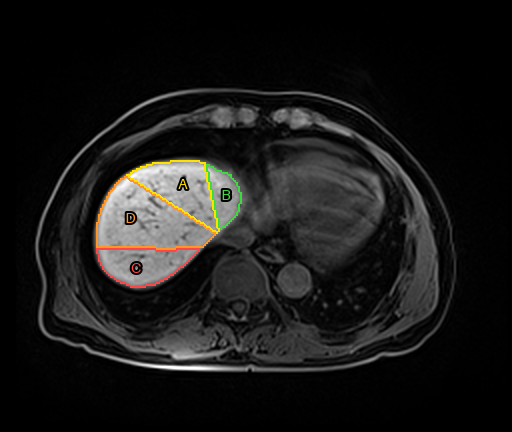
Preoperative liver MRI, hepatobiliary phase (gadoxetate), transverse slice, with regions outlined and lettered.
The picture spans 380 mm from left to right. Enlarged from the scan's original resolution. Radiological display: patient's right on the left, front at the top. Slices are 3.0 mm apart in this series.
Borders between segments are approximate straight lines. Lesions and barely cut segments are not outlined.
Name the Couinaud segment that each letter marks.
A: S4
B: S2
C: S7
D: S8